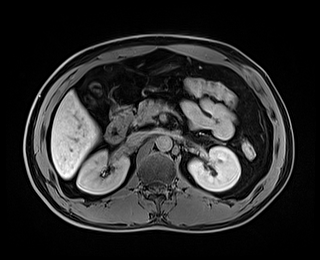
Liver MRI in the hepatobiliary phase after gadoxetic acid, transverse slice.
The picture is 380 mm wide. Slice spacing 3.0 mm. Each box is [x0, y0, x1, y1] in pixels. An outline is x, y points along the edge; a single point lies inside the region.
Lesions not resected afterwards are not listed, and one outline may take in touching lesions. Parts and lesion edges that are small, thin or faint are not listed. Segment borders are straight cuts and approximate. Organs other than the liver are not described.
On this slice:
- S5: outline 70,91 73,92 79,104 96,127 96,139 86,150 52,154 51,139 53,121 60,103
- S6: outline 87,150 88,150 76,169 69,177 63,177 59,173 53,161 52,155